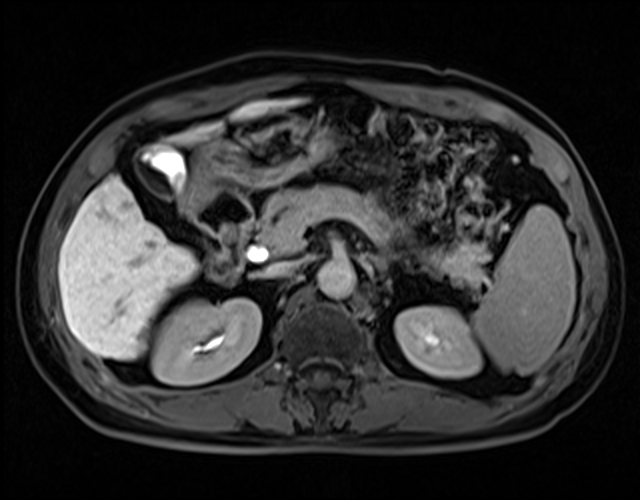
Gd-EOB-DTPA MRI, hepatobiliary phase, before liver resection, axial image.
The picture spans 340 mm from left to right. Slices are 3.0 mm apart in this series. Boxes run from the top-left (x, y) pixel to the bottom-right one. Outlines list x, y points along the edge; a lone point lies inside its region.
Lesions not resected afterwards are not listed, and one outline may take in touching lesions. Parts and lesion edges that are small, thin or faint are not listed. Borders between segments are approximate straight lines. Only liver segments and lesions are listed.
Located structures:
- Segment III: outline 292,98 299,98 301,101 299,103 294,103 293,105 270,109 261,115 256,115 255,117 234,117 234,112 238,108 241,108 250,102 257,102 258,100 291,100
- Segment V: outline 112,176 123,182 143,217 159,228 170,244 189,252 193,258 191,271 60,267 60,250 80,206
- Segment VI: outline 68,266 191,273 165,292 139,332 139,351 133,357 122,359 94,353 70,329 60,289 60,268
This slice passes through no resected lesion.